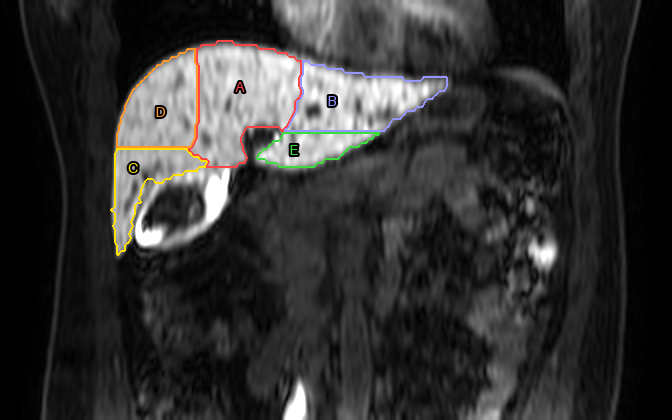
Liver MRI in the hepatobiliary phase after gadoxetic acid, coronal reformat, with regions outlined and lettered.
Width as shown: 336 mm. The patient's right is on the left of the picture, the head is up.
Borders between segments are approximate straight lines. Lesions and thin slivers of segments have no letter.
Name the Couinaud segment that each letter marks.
A: segment IV
B: segment II
C: segment V
D: segment VIII
E: segment III